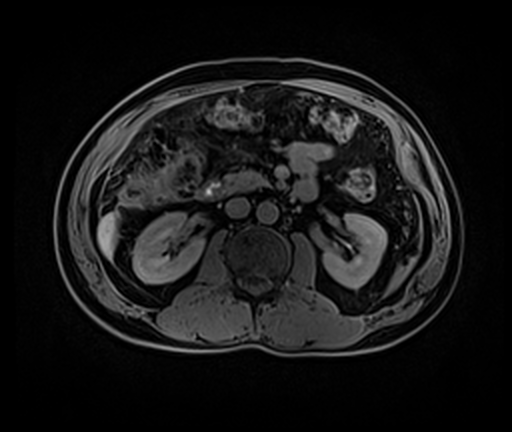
Preoperative liver MRI, hepatobiliary phase (gadoxetate), transverse slice.
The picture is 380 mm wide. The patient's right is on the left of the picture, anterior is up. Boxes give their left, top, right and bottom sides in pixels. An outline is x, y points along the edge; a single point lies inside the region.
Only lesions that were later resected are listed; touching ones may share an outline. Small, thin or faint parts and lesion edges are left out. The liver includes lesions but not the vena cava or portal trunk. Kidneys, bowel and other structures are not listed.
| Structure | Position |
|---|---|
| liver | outline (114, 210) (117, 210) (117, 213) (115, 214) (115, 241) (113, 242) (113, 249) (111, 250) (110, 261) (98, 249) (98, 232) (96, 231) (96, 224) (98, 223) (98, 218) (101, 218) (104, 214) (113, 212) |
| right paraspinal muscle group | outline (222, 296) (227, 296) (230, 304) (241, 304) (247, 310) (249, 319) (243, 335) (227, 339) (206, 339) (196, 331) (193, 339) (178, 339) (158, 327) (158, 316) (164, 310) (180, 306) (185, 308) |
| left paraspinal muscle group | outline (292, 304) (342, 318) (359, 318) (363, 322) (363, 329) (345, 343) (318, 343) (315, 339) (306, 339) (295, 345) (278, 343) (266, 335) (264, 318) (270, 312) (289, 316) |
No lesion that was later resected is cut by this slice.